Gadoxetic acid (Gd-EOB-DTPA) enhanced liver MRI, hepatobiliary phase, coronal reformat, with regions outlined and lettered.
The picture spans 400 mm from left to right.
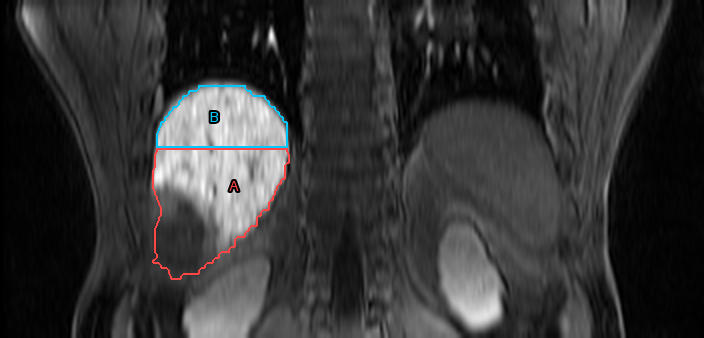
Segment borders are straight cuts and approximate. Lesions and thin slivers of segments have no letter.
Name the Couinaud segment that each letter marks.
A: S6
B: S7